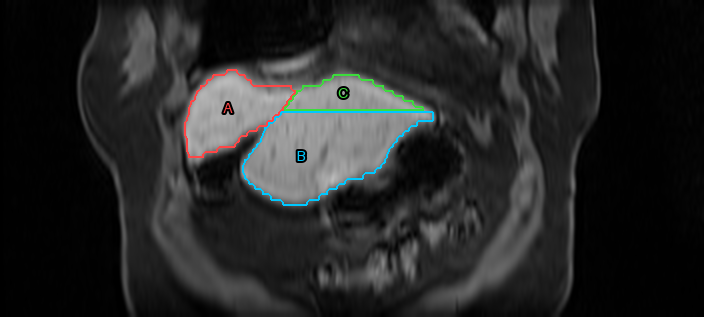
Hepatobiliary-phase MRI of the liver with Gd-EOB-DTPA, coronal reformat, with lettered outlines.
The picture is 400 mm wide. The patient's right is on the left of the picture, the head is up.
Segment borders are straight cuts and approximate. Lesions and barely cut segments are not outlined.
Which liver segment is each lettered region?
A: Couinaud segment IV
B: Couinaud segment III
C: Couinaud segment II